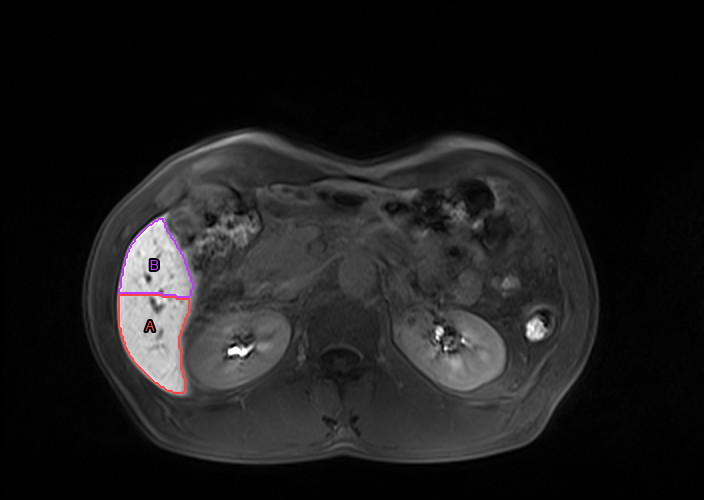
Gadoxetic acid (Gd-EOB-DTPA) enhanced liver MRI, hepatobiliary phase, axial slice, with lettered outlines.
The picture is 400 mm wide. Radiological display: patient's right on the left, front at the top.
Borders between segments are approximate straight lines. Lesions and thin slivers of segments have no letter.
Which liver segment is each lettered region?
A: S6
B: S5